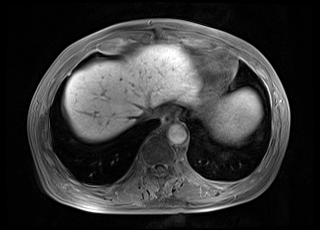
Liver MRI in the hepatobiliary phase after gadoxetic acid, axial image.
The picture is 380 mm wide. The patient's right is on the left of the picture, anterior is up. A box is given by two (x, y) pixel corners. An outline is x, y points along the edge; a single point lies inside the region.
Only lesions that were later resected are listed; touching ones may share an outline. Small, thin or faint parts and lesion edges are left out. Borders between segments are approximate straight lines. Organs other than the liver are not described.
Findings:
- Segment 2: outline (156, 45) (176, 46) (188, 57) (200, 83) (197, 92) (198, 101) (196, 103) (184, 103) (175, 98) (163, 100) (157, 104) (150, 103) (137, 53) (143, 49)
- Segment 4: outline (135, 54) (137, 56) (149, 101) (149, 104) (143, 107) (131, 101) (86, 68) (92, 64) (105, 61) (123, 61)
- Segment 7: outline (100, 117) (132, 117) (134, 121) (114, 135) (99, 140) (89, 140) (80, 136) (76, 133) (70, 121) (70, 118) (90, 119)
- Segment 8: outline (84, 69) (86, 69) (131, 102) (140, 107) (141, 112) (134, 116) (100, 116) (90, 118) (70, 117) (65, 106) (66, 87) (71, 77) (76, 72)
This slice passes through no resected lesion.